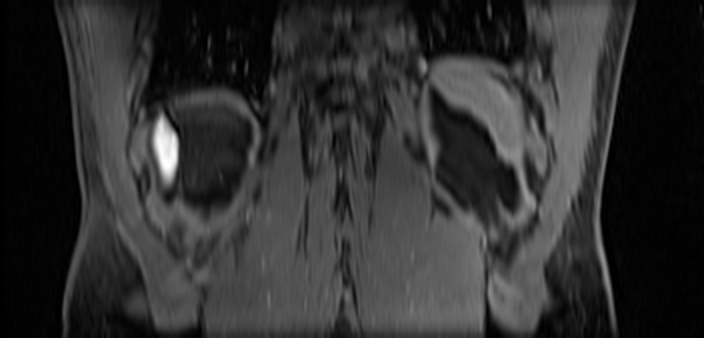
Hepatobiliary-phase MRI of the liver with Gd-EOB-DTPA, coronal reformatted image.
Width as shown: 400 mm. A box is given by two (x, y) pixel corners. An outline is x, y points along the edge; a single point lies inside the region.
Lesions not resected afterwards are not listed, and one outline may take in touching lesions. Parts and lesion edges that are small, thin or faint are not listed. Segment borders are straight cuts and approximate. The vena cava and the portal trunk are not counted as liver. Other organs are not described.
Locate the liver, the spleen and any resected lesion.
The liver is seen at (152, 116)-(177, 184). Spleen: outline (447, 90) (490, 90) (491, 98) (495, 101) (495, 104) (507, 116) (511, 117) (513, 130) (517, 133) (515, 146) (505, 147) (503, 142) (496, 141) (496, 128) (488, 120) (488, 117) (481, 115) (472, 104) (470, 94) (447, 94).